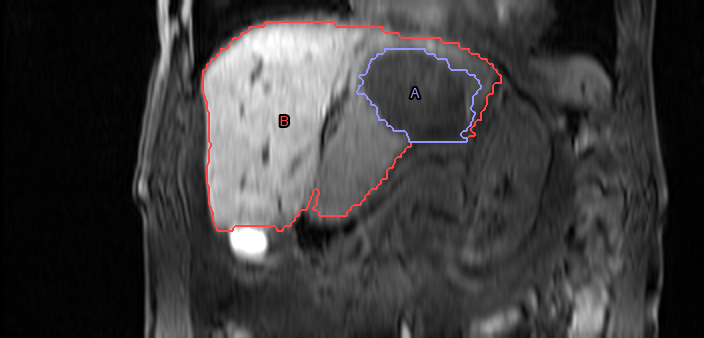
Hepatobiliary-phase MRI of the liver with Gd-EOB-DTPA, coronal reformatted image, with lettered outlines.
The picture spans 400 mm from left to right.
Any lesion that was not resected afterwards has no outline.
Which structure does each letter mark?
A: hepatic lesion (later resected)
B: liver